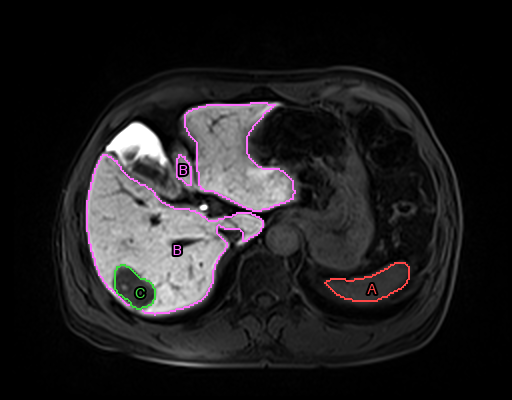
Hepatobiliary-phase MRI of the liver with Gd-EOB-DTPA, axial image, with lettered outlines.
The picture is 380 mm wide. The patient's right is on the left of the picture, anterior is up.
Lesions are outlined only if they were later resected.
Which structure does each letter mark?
A: spleen
B: liver
C: lesion (later resected)